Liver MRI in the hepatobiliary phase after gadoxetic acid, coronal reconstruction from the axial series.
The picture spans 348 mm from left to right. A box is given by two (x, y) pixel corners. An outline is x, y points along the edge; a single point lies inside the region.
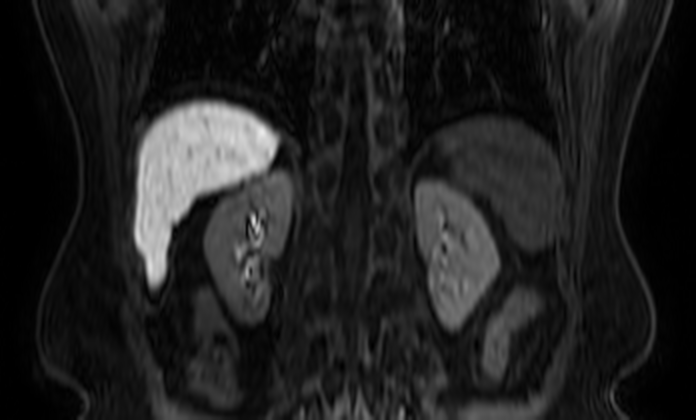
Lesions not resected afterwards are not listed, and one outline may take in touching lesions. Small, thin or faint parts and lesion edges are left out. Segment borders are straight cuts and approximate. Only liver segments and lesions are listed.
{"Couinaud segment VI": "outline (140, 160) (269, 162) (262, 171) (245, 175) (228, 187) (203, 191) (193, 197) (171, 225) (163, 274) (154, 282) (134, 234)", "Couinaud segment VII": "(140, 100)-(277, 159)"}